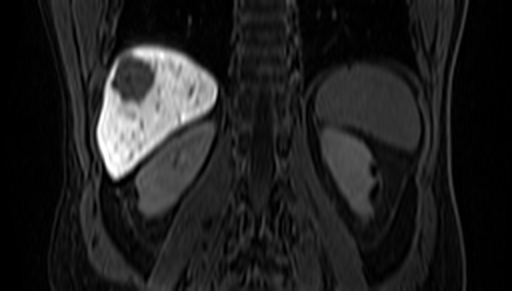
Gd-EOB-DTPA MRI, hepatobiliary phase, before liver resection, coronal reformatted image.
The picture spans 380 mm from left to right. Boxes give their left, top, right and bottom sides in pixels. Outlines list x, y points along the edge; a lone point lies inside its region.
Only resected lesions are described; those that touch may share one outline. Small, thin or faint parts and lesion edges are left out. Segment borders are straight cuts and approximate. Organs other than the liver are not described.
Segment VI: left=98, top=81, right=215, bottom=177. Segment VII lies at left=110, top=49, right=213, bottom=80. Hepatic lesion: left=112, top=53, right=155, bottom=104, in segments VI and VII, measuring 40 mm on this slice, hypointense to the surrounding liver.